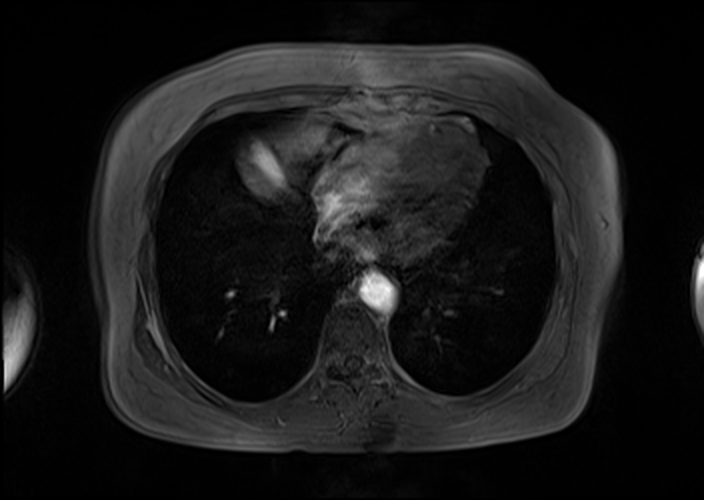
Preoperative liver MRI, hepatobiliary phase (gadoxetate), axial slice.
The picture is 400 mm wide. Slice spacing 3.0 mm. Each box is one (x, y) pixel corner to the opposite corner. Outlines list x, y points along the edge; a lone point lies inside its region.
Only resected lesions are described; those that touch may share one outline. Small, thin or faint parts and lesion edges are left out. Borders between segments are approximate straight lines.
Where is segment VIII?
Outline 258,146 263,146 264,148 267,148 267,151 275,158 275,161 277,162 277,167 281,170 281,177 283,178 283,185 276,185 258,167 258,164 256,163 256,160 254,159 254,150.
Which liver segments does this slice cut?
Segment VIII.